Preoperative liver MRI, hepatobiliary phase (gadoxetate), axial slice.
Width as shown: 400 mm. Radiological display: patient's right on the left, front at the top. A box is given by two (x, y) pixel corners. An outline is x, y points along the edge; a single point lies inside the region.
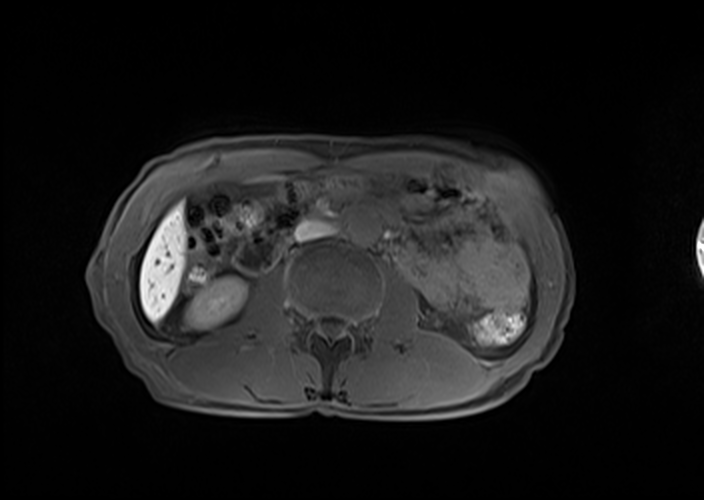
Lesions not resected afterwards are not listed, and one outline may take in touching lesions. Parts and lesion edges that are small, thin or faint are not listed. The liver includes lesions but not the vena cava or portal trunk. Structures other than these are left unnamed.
On this slice:
- Liver: (140, 198)-(185, 321)
- Right paraspinal muscle group: (178, 342)-(319, 403)
- Left paraspinal muscle group: (338, 352)-(477, 403)
No resected lesion lies on this slice.